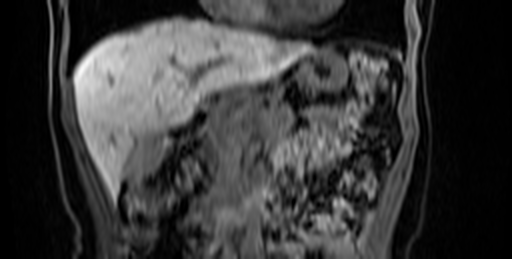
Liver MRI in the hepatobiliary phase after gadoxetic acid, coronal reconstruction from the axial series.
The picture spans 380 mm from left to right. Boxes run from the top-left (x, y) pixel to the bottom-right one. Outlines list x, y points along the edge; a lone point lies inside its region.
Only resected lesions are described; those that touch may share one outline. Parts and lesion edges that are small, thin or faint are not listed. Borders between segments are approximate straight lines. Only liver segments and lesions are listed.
Segment II (left lateral section, superior) lies at (210, 28) to (311, 68). Segment III (left lateral section, inferior) lies at (198, 69) to (281, 92). Segment IV (left medial section): outline 171,20 214,24 217,29 215,55 209,68 192,68 187,74 191,81 197,81 199,93 189,116 179,124 173,124 171,128 154,128 152,106 156,99 160,65 170,47. Segment V (right anterior section, inferior) is seen at outline 78,109 153,110 153,128 150,133 135,138 133,148 129,150 121,167 119,189 115,197 112,197 86,144 78,120. Segment VIII (right anterior section, superior) occupies (74, 20) to (169, 108).
This slice passes through no resected lesion.